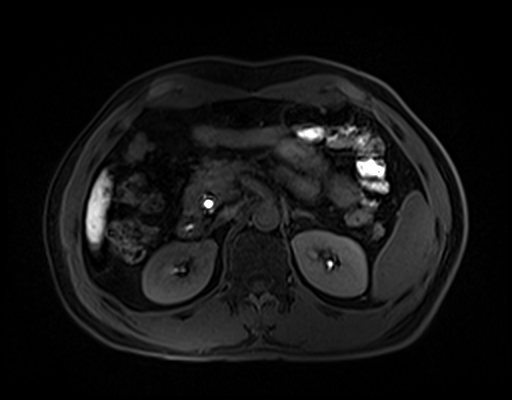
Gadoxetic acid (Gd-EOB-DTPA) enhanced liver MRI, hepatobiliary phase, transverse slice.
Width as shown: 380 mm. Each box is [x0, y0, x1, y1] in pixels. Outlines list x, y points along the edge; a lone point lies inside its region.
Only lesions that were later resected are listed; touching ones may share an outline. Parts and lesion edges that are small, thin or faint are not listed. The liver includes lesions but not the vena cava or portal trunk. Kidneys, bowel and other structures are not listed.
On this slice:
- Liver: outline 102,174 107,178 107,185 103,188 105,207 103,208 103,217 101,218 101,229 99,230 97,237 92,239 88,235 88,224 86,223 86,220 88,219 88,204 90,203 90,198 92,197 92,190 94,189 98,178
- Spleen: outline 412,192 417,192 421,196 427,210 431,228 429,255 417,275 401,291 391,297 378,297 374,293 374,272 380,256 400,223 402,206
- Right paraspinal muscle group: outline 222,302 229,306 229,313 234,316 238,315 240,304 253,304 259,312 257,323 250,325 247,337 237,343 209,347 168,343 150,337 142,327 142,320 146,318 191,318 200,308
- Left paraspinal muscle group: outline 300,302 313,304 336,318 379,318 381,325 365,341 351,347 284,345 274,337 274,328 264,319 264,310 273,306 282,314 293,314 296,304
No resected lesion lies on this slice.